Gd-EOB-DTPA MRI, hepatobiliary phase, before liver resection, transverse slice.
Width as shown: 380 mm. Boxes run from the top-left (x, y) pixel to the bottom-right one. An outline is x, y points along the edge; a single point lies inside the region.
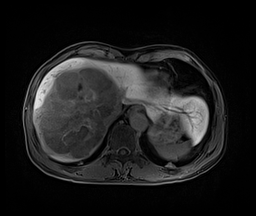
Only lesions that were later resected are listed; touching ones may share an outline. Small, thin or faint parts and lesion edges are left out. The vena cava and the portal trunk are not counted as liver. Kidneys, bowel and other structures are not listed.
The liver is seen at outline 77,57 133,64 143,72 153,88 180,97 193,96 203,100 209,110 209,123 203,139 193,145 182,128 180,118 173,111 166,112 154,120 149,117 142,103 119,102 105,119 101,141 90,154 73,161 53,158 42,149 36,134 34,100 44,77 58,64. The spleen occupies outline 187,141 190,142 189,148 184,154 178,156 176,159 168,158 162,155 156,149 157,146 174,145 180,143 184,143. Lesion: outline 85,67 104,70 117,87 119,101 111,113 104,117 104,130 89,154 74,158 53,154 42,141 39,116 45,109 46,99 53,89 58,73 66,69 78,70, longest diameter 147 mm here, hypointense to the surrounding liver.